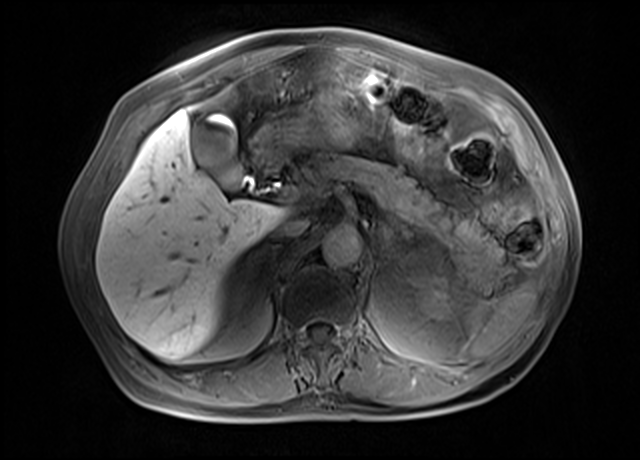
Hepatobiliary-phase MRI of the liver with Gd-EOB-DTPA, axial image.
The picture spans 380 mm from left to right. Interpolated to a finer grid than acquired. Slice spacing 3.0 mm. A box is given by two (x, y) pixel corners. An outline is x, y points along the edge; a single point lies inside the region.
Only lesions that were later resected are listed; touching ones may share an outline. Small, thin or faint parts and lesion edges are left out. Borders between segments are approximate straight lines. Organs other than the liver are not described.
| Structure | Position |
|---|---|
| segment 5 | outline (178, 112) (187, 120) (193, 167) (207, 176) (228, 202) (249, 200) (279, 210) (279, 219) (267, 231) (219, 235) (102, 233) (104, 214) (144, 142) |
| segment 6 | (96, 234)-(261, 359) |
This slice passes through no resected lesion.